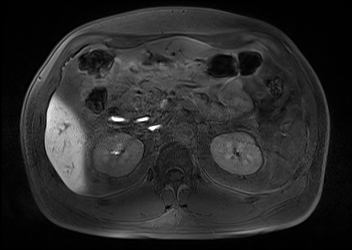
Hepatobiliary-phase MRI of the liver with Gd-EOB-DTPA, axial slice.
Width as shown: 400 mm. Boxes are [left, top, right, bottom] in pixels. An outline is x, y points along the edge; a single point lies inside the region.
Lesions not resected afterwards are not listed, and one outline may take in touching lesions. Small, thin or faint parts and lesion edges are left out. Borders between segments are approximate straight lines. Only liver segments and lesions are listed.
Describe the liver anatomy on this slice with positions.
Segment V (right anterior section, inferior) lies at outline 54,94 60,96 75,113 83,132 84,148 83,156 53,164 46,150 45,132 47,110. Segment VI (right posterior section, inferior) is seen at outline 80,157 83,157 84,187 81,190 76,191 71,189 64,182 53,165.
No resected lesion lies on this slice.